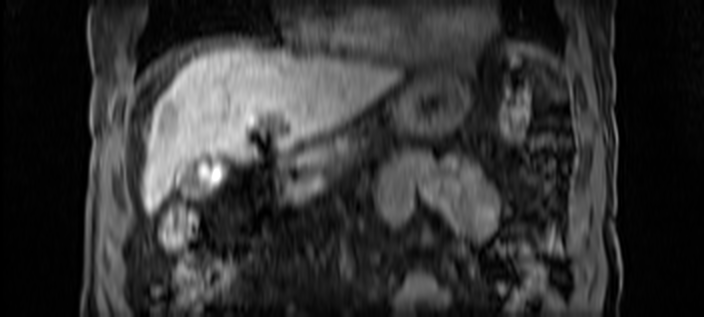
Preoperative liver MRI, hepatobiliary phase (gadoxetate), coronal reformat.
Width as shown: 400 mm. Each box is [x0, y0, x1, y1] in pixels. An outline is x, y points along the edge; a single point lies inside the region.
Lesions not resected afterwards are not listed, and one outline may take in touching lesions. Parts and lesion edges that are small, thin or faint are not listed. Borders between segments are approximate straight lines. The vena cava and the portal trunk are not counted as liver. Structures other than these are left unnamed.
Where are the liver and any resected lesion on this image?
Liver: outline 233,42 304,63 307,58 386,63 399,70 399,77 362,110 314,136 299,136 290,147 278,146 278,138 290,130 284,117 261,115 247,133 259,154 254,163 239,168 220,152 185,157 173,170 167,194 149,210 144,175 154,107 195,58. The focal liver lesion is seen at [152, 95, 183, 147], located in Couinaud segment IV, 31 mm across on this slice.